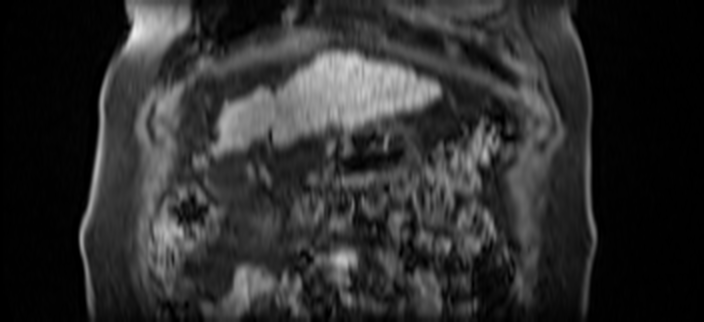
Hepatobiliary-phase MRI of the liver with Gd-EOB-DTPA, coronal reformat.
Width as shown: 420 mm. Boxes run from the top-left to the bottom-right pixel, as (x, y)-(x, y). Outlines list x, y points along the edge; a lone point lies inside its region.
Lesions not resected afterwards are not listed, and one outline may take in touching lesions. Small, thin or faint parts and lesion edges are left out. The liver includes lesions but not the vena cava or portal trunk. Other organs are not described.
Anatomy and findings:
- Liver: outline (329, 50) (354, 50) (384, 65) (410, 65) (416, 75) (433, 76) (439, 99) (401, 110) (396, 120) (299, 135) (290, 145) (274, 144) (271, 125) (268, 135) (255, 135) (255, 144) (244, 150) (210, 149) (218, 144) (216, 127) (226, 101) (242, 101) (252, 91) (274, 96) (297, 70) (307, 70) (315, 55)